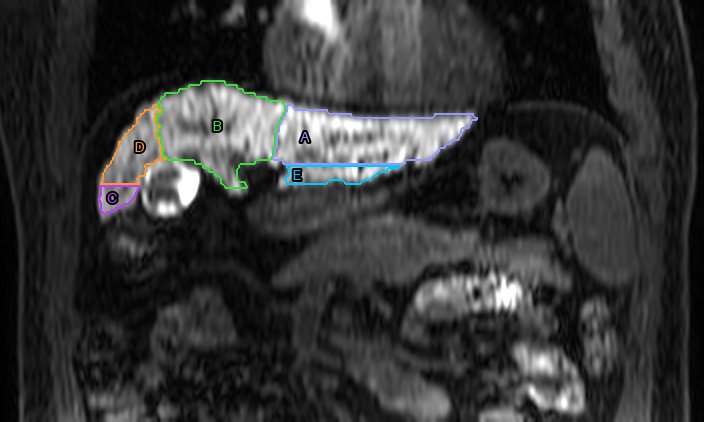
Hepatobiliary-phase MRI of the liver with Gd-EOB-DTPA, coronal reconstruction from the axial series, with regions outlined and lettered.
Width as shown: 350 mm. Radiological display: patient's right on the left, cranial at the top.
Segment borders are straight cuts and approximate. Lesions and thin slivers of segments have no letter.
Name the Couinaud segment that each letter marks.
A: segment II
B: segment IV
C: segment V
D: segment VIII
E: segment III